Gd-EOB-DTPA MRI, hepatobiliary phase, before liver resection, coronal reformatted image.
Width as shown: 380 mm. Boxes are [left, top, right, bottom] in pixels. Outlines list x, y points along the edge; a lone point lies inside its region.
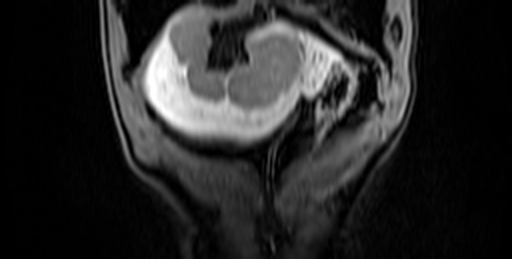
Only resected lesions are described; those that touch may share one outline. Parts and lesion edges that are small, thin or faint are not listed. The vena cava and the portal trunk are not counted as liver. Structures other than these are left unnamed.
Liver: outline 191,4 207,13 205,63 213,73 228,73 234,65 250,63 247,32 288,24 333,49 335,59 321,87 312,96 301,88 289,112 268,133 248,141 217,133 189,133 170,124 152,104 146,74 172,17. Liver lesion: outline 185,12 207,17 205,63 213,73 250,63 247,32 292,32 303,67 291,91 271,112 240,112 230,100 212,104 195,96 168,39 170,25 183,20, longest diameter 103 mm here, darker than the surrounding parenchyma.